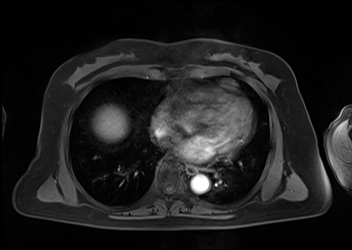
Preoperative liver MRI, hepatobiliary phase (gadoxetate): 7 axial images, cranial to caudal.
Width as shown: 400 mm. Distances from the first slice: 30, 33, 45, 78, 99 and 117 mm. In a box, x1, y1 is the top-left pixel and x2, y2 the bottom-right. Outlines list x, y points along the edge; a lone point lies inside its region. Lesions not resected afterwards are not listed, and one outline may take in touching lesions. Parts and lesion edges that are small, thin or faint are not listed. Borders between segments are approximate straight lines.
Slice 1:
Cuts segments IV and VIII.
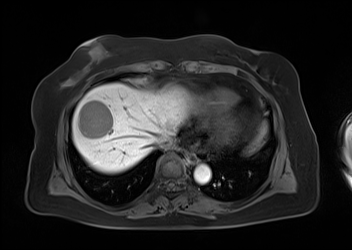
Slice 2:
Cuts segments II, IV, VII and VIII. Liver lesion at x1=78 y1=100 x2=112 y2=138, in segment VIII, measuring 46 mm on this slice, darker than the surrounding parenchyma.
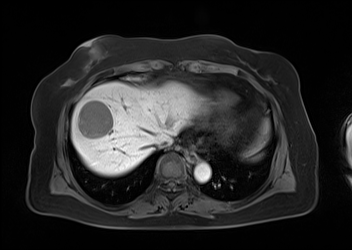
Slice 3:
Cuts segments I, II, IV, VII and VIII. Liver lesion at x1=77 y1=100 x2=112 y2=139, lying in segment VIII, longest diameter 46 mm here, hypointense relative to the liver.
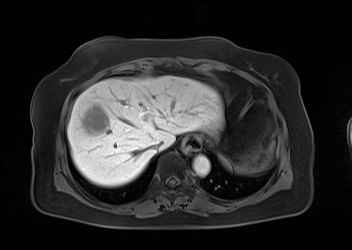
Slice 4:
Cuts segments I, II, IV, VII and VIII. Liver lesion at x1=82 y1=104 x2=109 y2=135, in segment VIII, measuring 37 mm on this slice, hypointense relative to the liver.
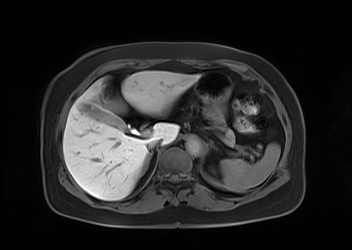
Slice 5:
Cuts segments I, III, IV, V and VI.
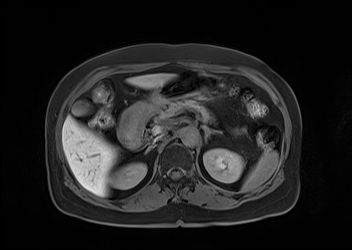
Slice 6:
Cuts segments III, V and VI.
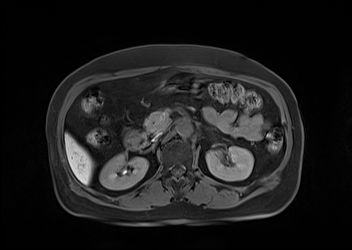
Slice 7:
Cuts the liver.
Impression: liver lesion in segment VIII, up to 46 mm across; later resected. Pathology result on record: hepatocellular carcinoma.